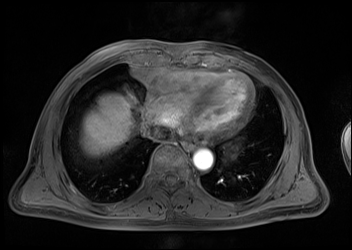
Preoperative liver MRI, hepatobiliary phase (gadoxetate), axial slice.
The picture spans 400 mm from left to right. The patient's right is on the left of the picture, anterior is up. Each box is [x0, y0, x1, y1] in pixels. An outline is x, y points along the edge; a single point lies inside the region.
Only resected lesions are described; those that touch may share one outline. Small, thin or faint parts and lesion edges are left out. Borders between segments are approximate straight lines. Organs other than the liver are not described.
S4: (119, 108). S8 is seen at (102, 132).
No lesion that was later resected is cut by this slice.